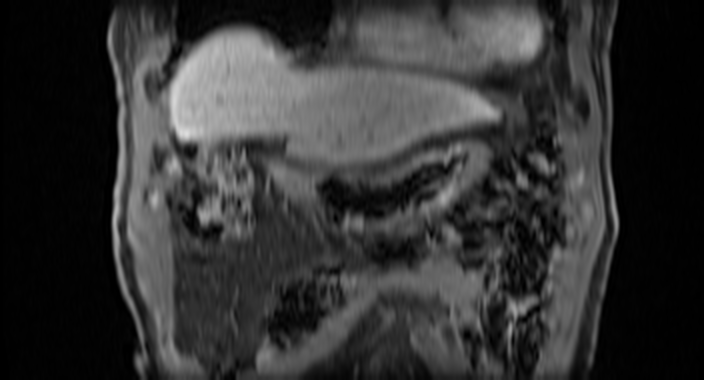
Gd-EOB-DTPA MRI, hepatobiliary phase, before liver resection, coronal reconstruction from the axial series.
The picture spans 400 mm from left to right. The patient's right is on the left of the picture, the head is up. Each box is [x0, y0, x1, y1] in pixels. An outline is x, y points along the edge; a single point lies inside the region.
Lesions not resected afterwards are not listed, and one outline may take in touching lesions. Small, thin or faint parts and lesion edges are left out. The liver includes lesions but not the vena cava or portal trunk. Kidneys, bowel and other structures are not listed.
The liver lies at outline 223,26 252,26 267,38 269,48 287,59 293,74 320,74 322,69 430,74 433,79 450,79 452,84 476,90 497,106 501,120 433,131 402,152 375,157 372,163 291,163 284,136 211,136 209,141 180,141 166,104 168,85 190,48 196,48 207,32 220,32.
No resected lesion lies on this slice.